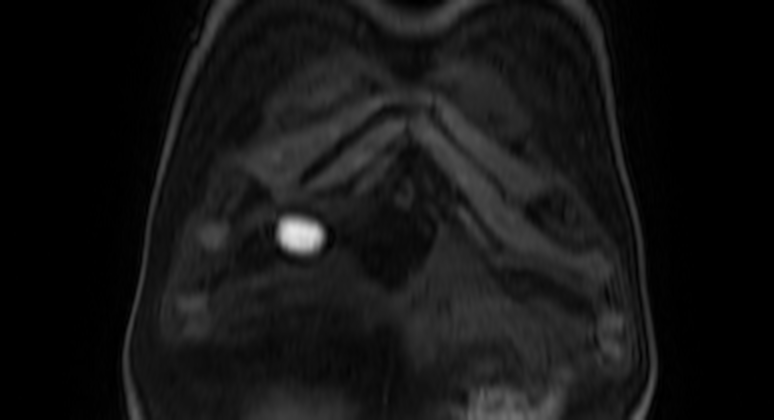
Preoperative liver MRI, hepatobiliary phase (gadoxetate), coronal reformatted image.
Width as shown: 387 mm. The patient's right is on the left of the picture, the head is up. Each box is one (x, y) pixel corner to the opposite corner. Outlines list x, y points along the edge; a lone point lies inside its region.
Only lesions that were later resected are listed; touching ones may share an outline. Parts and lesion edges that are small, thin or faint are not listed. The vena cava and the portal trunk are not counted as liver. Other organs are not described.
Liver: outline 279,216 300,216 303,220 312,220 312,223 305,223 303,226 305,228 318,228 321,232 327,233 327,238 321,239 315,245 317,248 324,248 325,250 279,251 278,241 270,237 284,236 286,233 280,229 290,226 288,223 275,223 274,221.
No resected lesion lies on this slice.